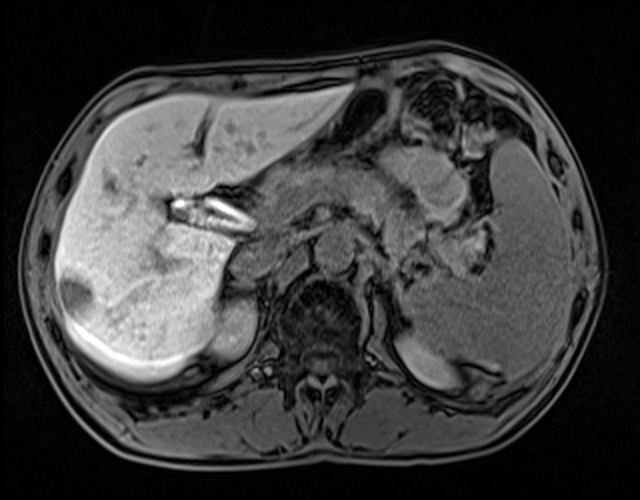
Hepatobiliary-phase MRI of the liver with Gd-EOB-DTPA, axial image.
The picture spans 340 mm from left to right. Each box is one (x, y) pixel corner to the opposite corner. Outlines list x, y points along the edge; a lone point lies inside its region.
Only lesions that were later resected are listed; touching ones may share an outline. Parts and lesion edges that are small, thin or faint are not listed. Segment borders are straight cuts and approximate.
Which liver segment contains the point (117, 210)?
Segment V (right anterior section, inferior).
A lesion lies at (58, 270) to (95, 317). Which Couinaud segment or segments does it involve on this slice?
Segment VI.
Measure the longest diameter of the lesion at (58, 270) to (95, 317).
About 27 mm.
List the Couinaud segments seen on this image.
Segments III, IV, V and VI.
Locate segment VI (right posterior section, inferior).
Outline 176,252 227,252 211,300 211,337 185,362 185,367 169,379 124,379 88,357 72,341 56,291 56,260 70,256.
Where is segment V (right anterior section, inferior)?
Outline 98,142 133,162 171,192 161,198 161,211 168,222 223,236 229,240 229,251 70,255 56,259 66,210.
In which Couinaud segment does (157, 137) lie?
Segment IV (left medial section).
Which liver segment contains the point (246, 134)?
Segment III (left lateral section, inferior).